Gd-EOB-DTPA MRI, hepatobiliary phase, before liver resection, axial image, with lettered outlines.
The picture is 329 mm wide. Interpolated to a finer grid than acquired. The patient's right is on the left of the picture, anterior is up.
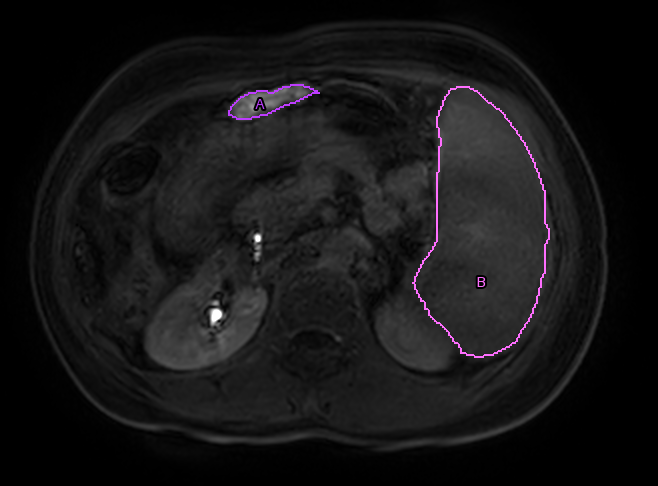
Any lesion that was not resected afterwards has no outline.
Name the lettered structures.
A: liver
B: spleen